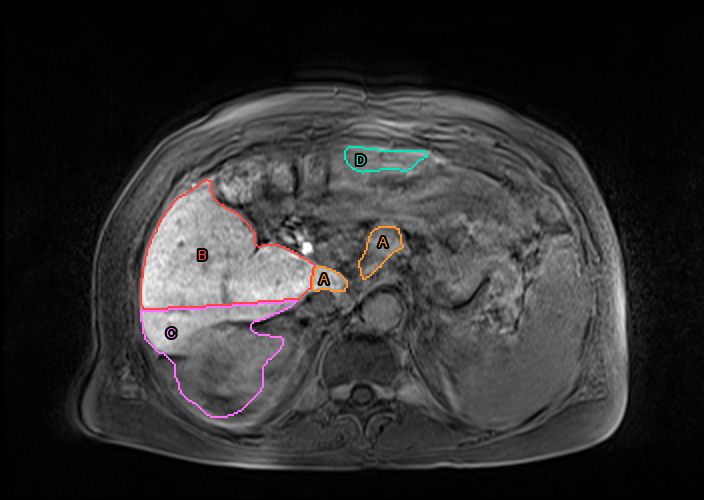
Preoperative liver MRI, hepatobiliary phase (gadoxetate), transverse slice, with lettered outlines.
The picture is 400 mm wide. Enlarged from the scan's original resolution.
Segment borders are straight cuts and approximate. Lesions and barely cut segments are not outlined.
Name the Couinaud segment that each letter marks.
A: segment I (caudate lobe)
B: segment V (right anterior section, inferior)
C: segment VI (right posterior section, inferior)
D: segment III (left lateral section, inferior)